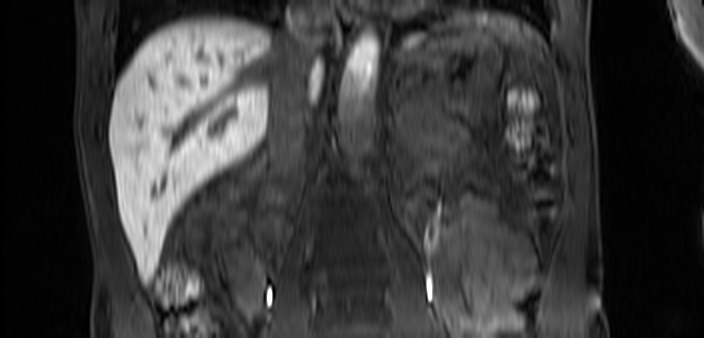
Gd-EOB-DTPA MRI, hepatobiliary phase, before liver resection, coronal reconstruction from the axial series.
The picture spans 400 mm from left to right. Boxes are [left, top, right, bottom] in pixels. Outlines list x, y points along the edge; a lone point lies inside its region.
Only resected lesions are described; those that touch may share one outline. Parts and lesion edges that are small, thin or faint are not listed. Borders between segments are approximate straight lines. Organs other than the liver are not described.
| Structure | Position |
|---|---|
| segment 1 | outline 315,58 322,58 323,59 323,77 321,80 321,88 317,98 316,99 309,99 308,98 308,80 310,77 310,70 |
| segment 5 | outline 112,111 267,111 267,120 265,126 249,126 246,131 209,131 206,135 204,131 177,131 174,126 165,126 162,120 154,120 152,115 112,115 |
| segment 6 | outline 111,116 152,116 177,132 204,132 206,136 209,132 265,127 252,147 202,179 169,217 148,284 142,283 122,225 110,151 |
| segment 8 | outline 187,16 228,16 265,33 269,46 257,61 265,64 269,75 267,110 126,110 130,101 116,91 138,48 163,26 184,21 |